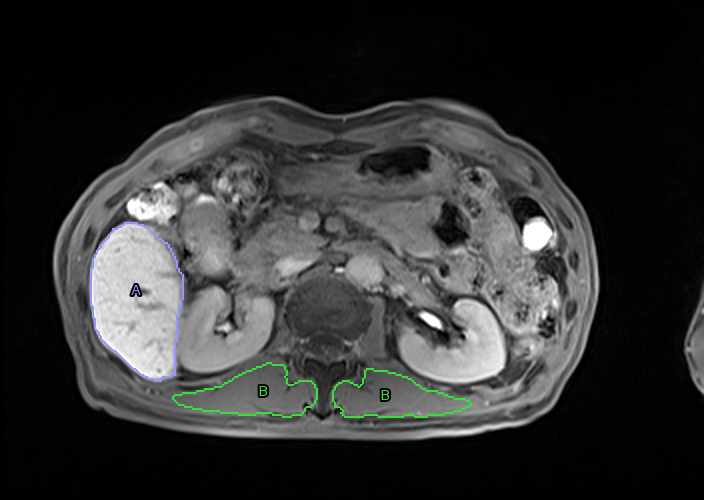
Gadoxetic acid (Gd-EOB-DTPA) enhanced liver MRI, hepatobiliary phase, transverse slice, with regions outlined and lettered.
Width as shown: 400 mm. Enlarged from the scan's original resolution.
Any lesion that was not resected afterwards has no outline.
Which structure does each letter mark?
A: liver
B: paraspinal muscle group (erector spinae)